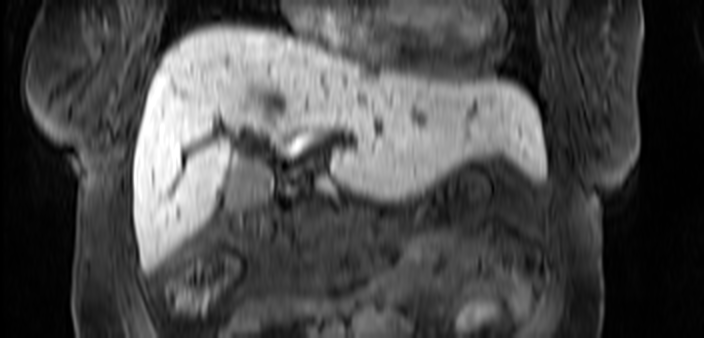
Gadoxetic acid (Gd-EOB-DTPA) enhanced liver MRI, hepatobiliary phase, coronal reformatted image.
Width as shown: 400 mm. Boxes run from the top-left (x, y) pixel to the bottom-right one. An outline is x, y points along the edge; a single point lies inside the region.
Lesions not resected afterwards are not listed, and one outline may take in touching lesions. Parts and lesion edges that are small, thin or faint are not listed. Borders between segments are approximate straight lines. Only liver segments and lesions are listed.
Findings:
- Segment II: outline 359,68 412,74 415,79 434,79 437,85 506,79 535,101 545,141 354,142 348,122 358,88 354,70
- Segment III: outline 545,142 549,167 542,184 535,184 506,152 483,152 455,163 439,175 438,184 429,184 412,200 352,194 330,172 332,154 354,143
- Segment IV: outline 268,37 292,37 295,42 312,42 315,48 325,48 335,58 359,64 353,70 357,75 357,88 347,131 313,131 310,136 293,136 290,142 264,141
- Segment V: outline 135,142 253,143 248,152 241,152 227,165 217,199 203,225 179,252 156,268 142,267 136,246 132,209 134,191 130,178
- Segment VIII: outline 219,21 256,26 267,37 263,141 137,142 142,101 162,54 189,32 198,32 201,26 217,26